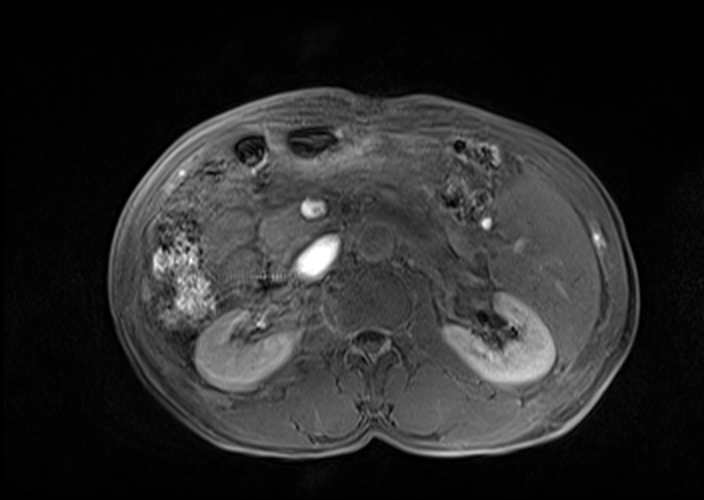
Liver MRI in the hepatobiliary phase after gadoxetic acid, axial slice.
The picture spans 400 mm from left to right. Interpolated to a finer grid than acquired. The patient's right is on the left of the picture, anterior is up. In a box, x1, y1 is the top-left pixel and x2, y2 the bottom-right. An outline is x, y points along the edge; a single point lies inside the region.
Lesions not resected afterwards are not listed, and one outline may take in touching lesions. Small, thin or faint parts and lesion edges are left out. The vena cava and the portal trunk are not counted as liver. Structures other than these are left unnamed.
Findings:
- Spleen: x1=488 y1=180 x2=599 y2=363
- Right paraspinal musculature: x1=216 y1=370 x2=359 y2=445
- Left paraspinal musculature: x1=382 y1=368 x2=517 y2=445
No resected lesion lies on this slice.